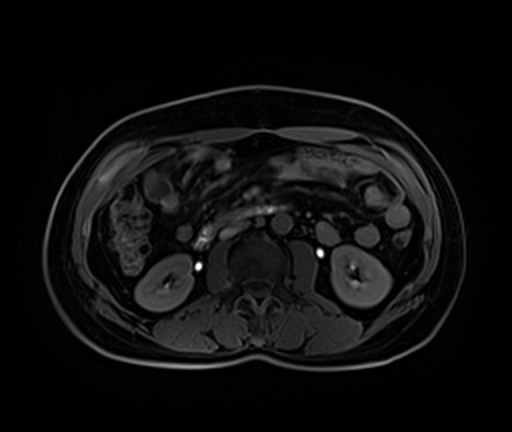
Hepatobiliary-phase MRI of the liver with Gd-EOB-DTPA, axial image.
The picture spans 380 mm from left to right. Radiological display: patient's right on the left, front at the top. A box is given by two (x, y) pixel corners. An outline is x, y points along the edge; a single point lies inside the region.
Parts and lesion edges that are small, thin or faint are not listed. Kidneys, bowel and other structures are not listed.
The right paraspinal muscle group (erector spinae) lies at outline (212, 306) (237, 312) (247, 322) (245, 345) (234, 347) (218, 341) (211, 327) (201, 332) (217, 344) (217, 349) (211, 353) (176, 349) (156, 339) (154, 330) (160, 322) (187, 318). Left paraspinal muscle group (erector spinae): outline (292, 308) (298, 312) (303, 312) (304, 308) (321, 308) (328, 314) (353, 318) (361, 322) (363, 331) (353, 343) (339, 349) (312, 351) (306, 347) (310, 340) (305, 337) (299, 347) (282, 347) (272, 335) (272, 322) (280, 312).